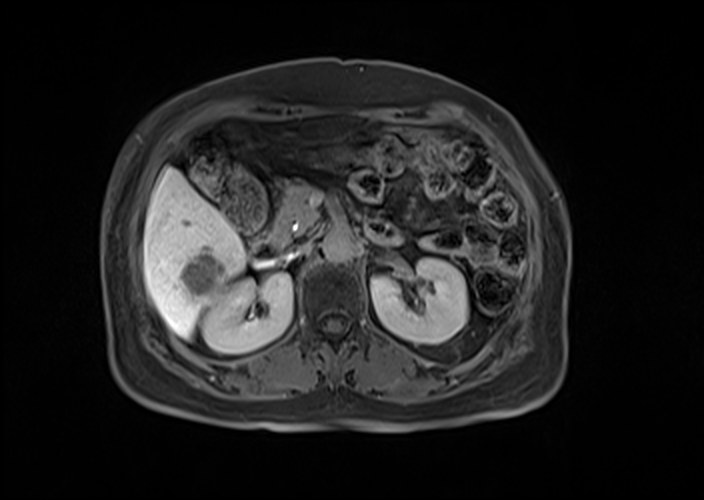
Liver MRI in the hepatobiliary phase after gadoxetic acid, axial slice.
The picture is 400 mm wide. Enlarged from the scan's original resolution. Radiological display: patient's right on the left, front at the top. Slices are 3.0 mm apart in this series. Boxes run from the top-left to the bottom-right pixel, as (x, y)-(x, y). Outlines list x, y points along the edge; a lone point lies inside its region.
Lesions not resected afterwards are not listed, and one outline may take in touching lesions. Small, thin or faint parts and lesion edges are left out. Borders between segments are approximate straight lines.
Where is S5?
Outline (168, 164) (237, 232) (243, 242) (245, 257) (144, 259) (144, 224) (152, 190).
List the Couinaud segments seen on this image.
S5 and S6.
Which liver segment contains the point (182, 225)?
S5.
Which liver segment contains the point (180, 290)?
S6.